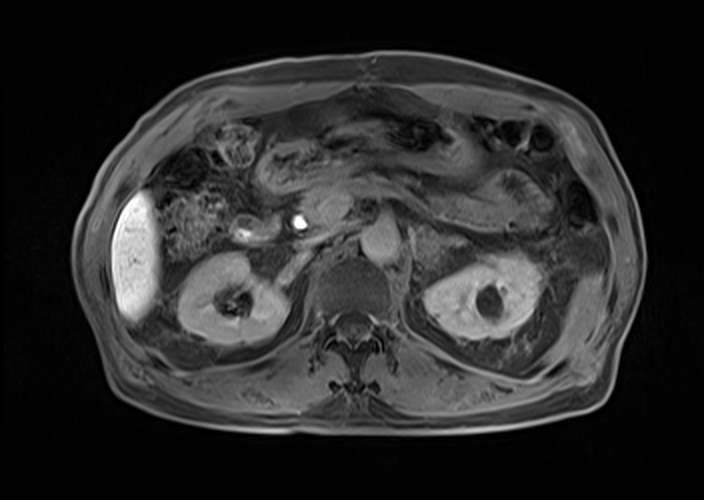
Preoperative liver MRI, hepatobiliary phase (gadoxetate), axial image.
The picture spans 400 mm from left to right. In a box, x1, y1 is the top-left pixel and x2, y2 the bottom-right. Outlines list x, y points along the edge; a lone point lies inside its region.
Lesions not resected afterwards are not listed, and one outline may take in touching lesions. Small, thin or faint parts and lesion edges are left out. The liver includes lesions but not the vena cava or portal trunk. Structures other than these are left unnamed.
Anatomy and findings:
- Liver: outline 138,192 147,192 153,210 159,254 157,291 149,309 137,319 130,319 118,309 114,293 112,238 122,210
- Spleen: outline 586,278 595,280 595,285 599,286 599,297 595,298 593,313 591,319 587,320 587,325 576,329 570,325 572,296 576,295 578,286 583,284
- Right back muscle group (paraspinal): outline 300,352 309,354 312,374 328,356 345,364 347,379 343,385 335,379 327,382 331,392 327,401 299,411 234,411 206,403 196,395 202,384 251,378
- Left back muscle group (paraspinal): outline 400,350 458,382 477,380 489,393 475,405 449,413 410,413 386,403 380,399 375,381 364,383 362,368 372,354 381,354 389,375 397,382
No resected lesion lies on this slice.